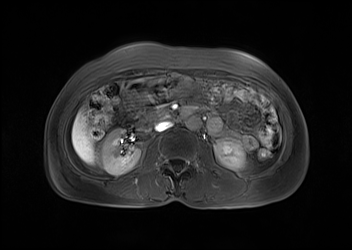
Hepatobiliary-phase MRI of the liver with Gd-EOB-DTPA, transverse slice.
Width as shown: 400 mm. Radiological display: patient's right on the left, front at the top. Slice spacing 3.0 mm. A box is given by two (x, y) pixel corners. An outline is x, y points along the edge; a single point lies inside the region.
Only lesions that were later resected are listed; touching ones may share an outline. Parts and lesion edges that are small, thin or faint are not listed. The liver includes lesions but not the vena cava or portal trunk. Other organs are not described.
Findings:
- Liver: (73, 113)-(93, 162)
- Right paraspinal muscle group (erector spinae): (153, 184)
- Left paraspinal muscle group (erector spinae): (204, 186)